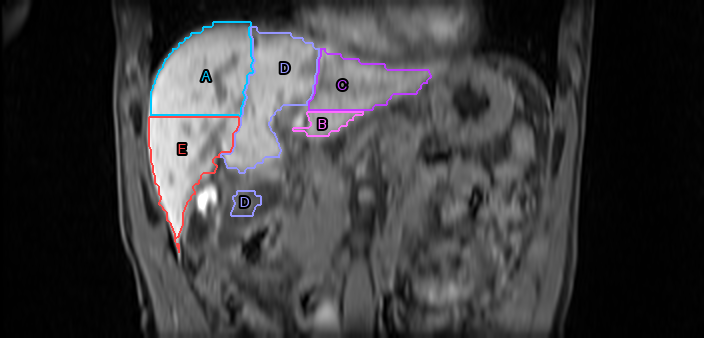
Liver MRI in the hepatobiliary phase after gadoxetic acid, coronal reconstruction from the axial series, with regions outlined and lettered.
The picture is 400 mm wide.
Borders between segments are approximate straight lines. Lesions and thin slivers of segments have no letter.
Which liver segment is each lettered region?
A: segment VIII
B: segment III
C: segment II
D: segment IV
E: segment V